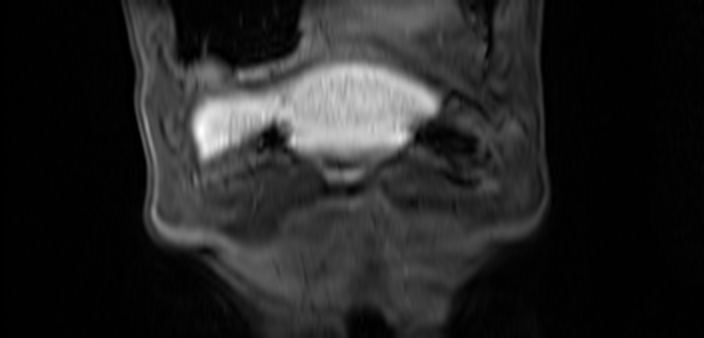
Gadoxetic acid (Gd-EOB-DTPA) enhanced liver MRI, hepatobiliary phase, coronal reformat.
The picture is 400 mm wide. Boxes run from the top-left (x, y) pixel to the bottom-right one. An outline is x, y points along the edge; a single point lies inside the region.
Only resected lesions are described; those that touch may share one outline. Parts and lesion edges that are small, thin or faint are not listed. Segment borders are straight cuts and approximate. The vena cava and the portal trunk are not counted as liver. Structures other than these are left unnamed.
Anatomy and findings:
- Liver: (194, 63) to (437, 157)
This slice passes through no resected lesion.